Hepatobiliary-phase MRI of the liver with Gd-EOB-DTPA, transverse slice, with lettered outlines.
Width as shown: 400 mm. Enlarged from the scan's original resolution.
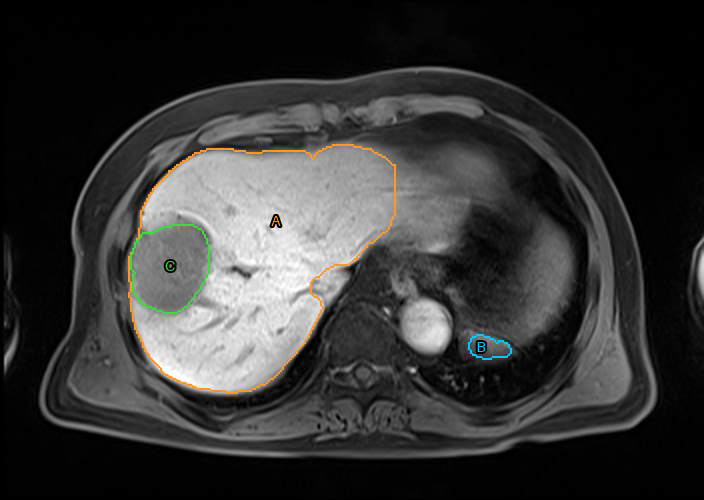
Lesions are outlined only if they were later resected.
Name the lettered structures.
A: liver
B: spleen
C: lesion (later resected)